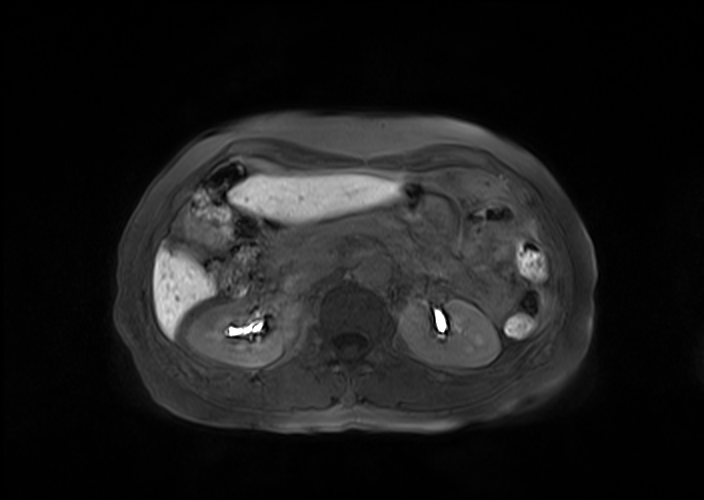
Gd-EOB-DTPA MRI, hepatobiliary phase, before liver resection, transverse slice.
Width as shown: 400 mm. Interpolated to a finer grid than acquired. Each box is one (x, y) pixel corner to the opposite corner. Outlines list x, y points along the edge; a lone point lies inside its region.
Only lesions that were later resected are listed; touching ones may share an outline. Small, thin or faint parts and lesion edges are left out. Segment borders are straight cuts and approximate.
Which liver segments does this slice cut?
Segments 3, 5 and 6.
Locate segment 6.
Outline 192,294 209,295 194,301 177,320 177,323 173,328 173,333 166,333 162,327 162,324 160,323 160,320 158,319 158,312 156,311 156,298 191,296.
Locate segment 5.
Outline 160,252 185,258 199,266 203,275 211,284 211,293 156,297 154,295 154,266 156,265 156,256.
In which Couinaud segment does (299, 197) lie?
Segment 3.
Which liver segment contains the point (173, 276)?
Segment 5.